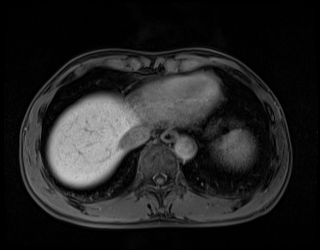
Gadoxetic acid (Gd-EOB-DTPA) enhanced liver MRI, hepatobiliary phase: 8 axial slices through the liver, ordered from head to feet.
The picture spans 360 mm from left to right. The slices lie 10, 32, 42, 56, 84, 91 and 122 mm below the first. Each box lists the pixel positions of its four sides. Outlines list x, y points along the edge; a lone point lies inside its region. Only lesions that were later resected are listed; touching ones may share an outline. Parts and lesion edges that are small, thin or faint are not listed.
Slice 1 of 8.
Cuts the liver.
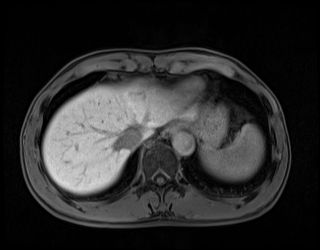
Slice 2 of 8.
Cuts the liver.
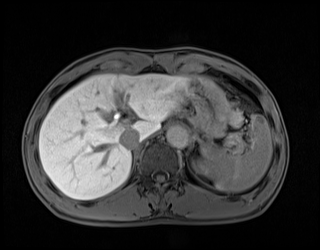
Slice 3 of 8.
Cuts the liver.
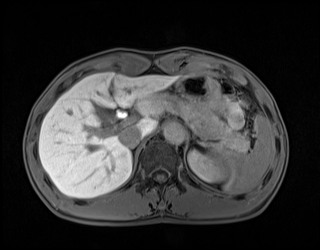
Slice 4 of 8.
Cuts the liver. Hepatic lesion at left=65, top=107, right=73, bottom=116, 11 mm across on this slice, hypointense relative to the liver.
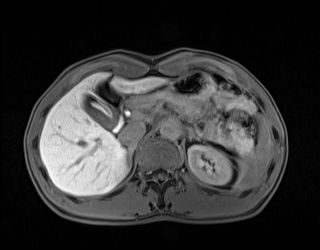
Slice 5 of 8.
Cuts the liver.
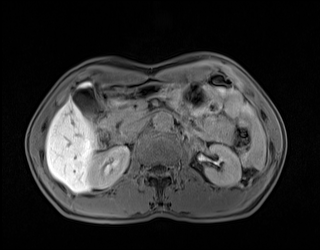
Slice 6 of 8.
Cuts the liver.
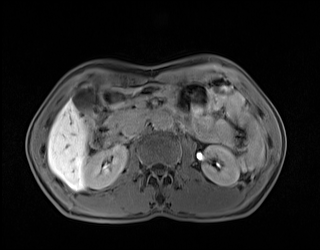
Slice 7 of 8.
Cuts the liver.
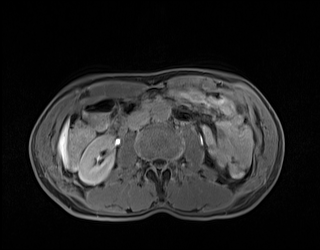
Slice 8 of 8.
Cuts the liver.
Overall: hepatic lesion, up to 11 mm across; later resected. Histology of the resected specimen: hepatocellular carcinoma. Pathology of the surrounding liver: fibrosis or cirrhosis.